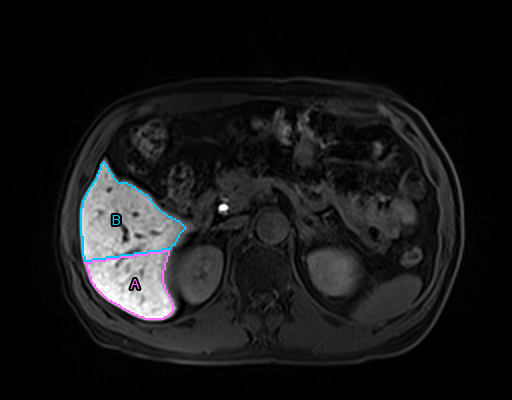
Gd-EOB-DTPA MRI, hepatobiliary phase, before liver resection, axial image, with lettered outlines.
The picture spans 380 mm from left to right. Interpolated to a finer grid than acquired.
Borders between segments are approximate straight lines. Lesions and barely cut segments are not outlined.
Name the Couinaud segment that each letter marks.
A: segment VI
B: segment V